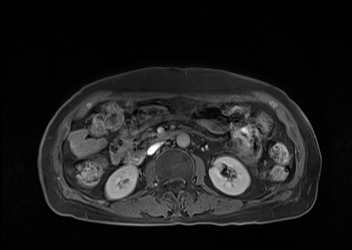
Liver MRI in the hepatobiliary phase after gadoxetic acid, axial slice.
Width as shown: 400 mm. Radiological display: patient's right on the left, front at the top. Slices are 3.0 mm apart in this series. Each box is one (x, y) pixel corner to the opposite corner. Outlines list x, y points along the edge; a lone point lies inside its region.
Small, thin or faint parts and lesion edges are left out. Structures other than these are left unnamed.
The right back muscle group (paraspinal) lies at outline 147,196 151,196 156,201 163,198 170,199 172,207 166,216 150,215 146,212 142,212 140,215 127,215 114,210 111,206 118,202 134,203 137,200. The left back muscle group (paraspinal) lies at outline 201,194 221,200 237,200 241,204 238,208 229,212 216,213 214,209 208,208 203,212 196,212 190,215 183,208 182,199 190,196 196,202.